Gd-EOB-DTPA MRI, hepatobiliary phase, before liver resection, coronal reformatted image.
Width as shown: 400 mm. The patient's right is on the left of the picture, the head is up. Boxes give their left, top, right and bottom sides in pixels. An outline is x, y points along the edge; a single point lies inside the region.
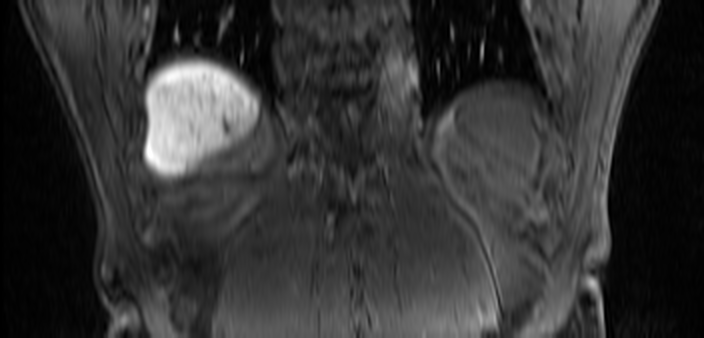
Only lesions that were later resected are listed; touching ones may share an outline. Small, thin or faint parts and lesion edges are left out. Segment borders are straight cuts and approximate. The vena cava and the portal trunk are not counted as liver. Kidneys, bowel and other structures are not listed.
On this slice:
- Liver: left=146, top=63, right=257, bottom=173
- Spleen: left=462, top=95, right=533, bottom=168
No lesion that was later resected is cut by this slice.